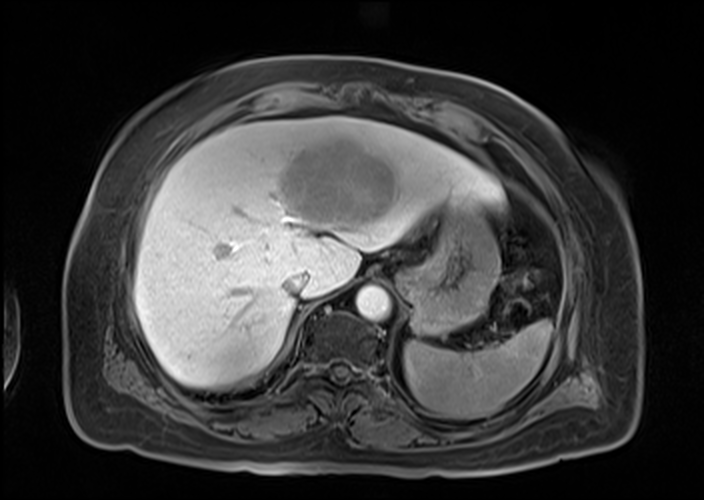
Hepatobiliary-phase MRI of the liver with Gd-EOB-DTPA, transverse slice.
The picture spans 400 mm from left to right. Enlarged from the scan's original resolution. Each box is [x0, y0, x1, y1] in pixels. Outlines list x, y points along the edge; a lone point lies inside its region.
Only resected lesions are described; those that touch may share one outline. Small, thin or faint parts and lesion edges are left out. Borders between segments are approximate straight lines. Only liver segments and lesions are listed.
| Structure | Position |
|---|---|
| S1 | (331, 263) |
| S2 | (372, 181) |
| S4 | (272, 165) |
| S7 | (206, 339) |
| S8 | (200, 235) |
| hepatic lesion | [280, 132, 395, 225]; in S2 with extension into S4; measuring 67 mm on this slice; hypointense to the surrounding liver |